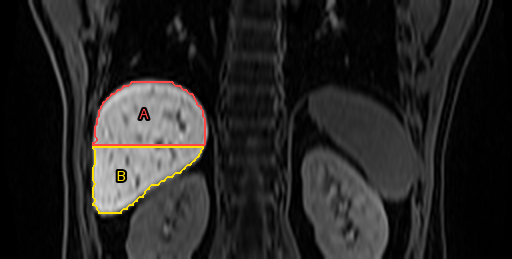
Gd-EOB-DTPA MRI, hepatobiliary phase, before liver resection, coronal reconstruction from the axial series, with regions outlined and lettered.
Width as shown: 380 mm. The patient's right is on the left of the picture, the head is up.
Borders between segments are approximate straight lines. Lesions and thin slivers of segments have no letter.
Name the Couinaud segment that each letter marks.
A: segment VII
B: segment VI